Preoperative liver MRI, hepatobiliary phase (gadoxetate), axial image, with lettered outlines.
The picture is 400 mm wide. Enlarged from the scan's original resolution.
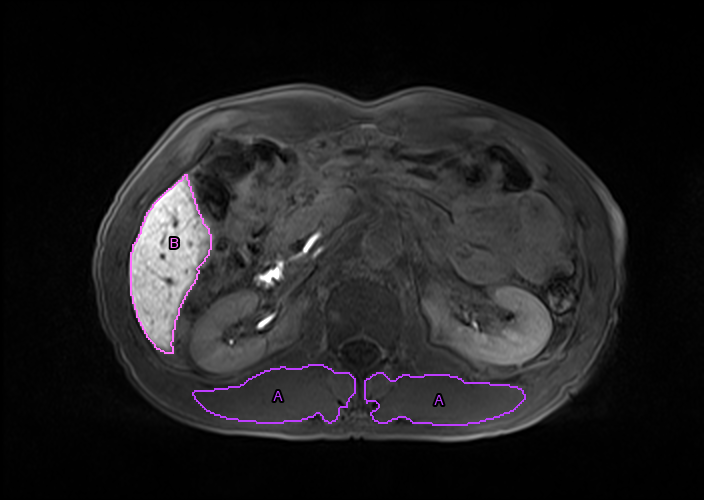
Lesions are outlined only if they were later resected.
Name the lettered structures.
A: back muscle group (paraspinal)
B: liver